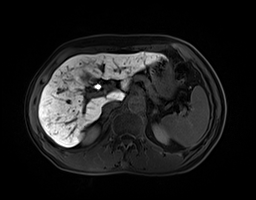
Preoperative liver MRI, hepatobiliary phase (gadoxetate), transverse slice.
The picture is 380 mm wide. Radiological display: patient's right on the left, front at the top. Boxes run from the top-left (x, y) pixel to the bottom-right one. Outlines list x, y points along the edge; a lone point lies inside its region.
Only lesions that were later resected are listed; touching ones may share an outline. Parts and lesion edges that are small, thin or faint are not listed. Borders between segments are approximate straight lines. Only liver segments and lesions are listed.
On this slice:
- Segment 1: (106, 90) to (124, 100) and (121, 79) to (128, 89)
- Segment 3: (103, 52) to (164, 79)
- Segment 4: outline 96,54 102,54 102,62 98,65 98,68 102,74 102,77 96,77 88,72 82,72 74,64 67,60 78,55
- Segment 5: (40, 61) to (84, 105) and (87, 97) to (106, 105)
- Segment 6: (39, 105) to (101, 146)
No lesion that was later resected is cut by this slice.